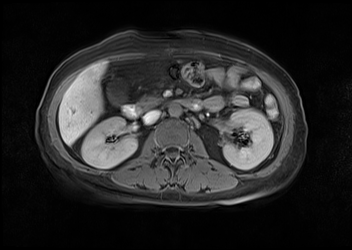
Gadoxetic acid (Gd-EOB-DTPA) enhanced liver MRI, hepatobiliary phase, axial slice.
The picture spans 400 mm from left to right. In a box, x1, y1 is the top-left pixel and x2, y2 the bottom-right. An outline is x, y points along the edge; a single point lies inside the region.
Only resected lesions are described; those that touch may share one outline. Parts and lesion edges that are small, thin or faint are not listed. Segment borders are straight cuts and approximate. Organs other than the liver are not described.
S5 is seen at outline 104,59 109,59 109,61 106,69 101,74 99,79 99,85 102,92 102,111 82,135 71,145 68,145 61,134 59,126 59,107 61,101 67,89 84,69 97,61.
No resected lesion lies on this slice.